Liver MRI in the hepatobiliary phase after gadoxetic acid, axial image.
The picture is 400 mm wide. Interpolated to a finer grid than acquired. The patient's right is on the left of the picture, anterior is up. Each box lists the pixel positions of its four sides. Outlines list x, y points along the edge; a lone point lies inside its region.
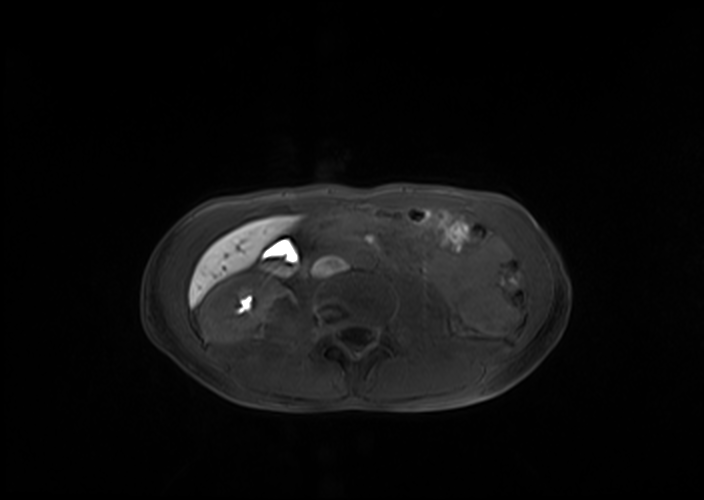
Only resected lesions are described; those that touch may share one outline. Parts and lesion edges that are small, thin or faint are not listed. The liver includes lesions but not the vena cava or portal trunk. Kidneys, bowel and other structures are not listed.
{"liver": "outline (274, 216) (299, 216) (301, 221) (278, 235) (269, 244) (269, 247) (266, 247) (257, 256) (255, 263) (230, 271) (217, 281) (214, 281) (205, 299) (195, 309) (193, 307) (190, 309) (188, 307) (190, 274) (196, 269) (204, 252) (214, 242) (223, 238) (232, 230) (245, 226) (250, 222) (262, 218) (273, 218)", "right paraspinal muscle group (erector spinae)": "(290, 376)", "left paraspinal muscle group (erector spinae)": "(424, 374)"}